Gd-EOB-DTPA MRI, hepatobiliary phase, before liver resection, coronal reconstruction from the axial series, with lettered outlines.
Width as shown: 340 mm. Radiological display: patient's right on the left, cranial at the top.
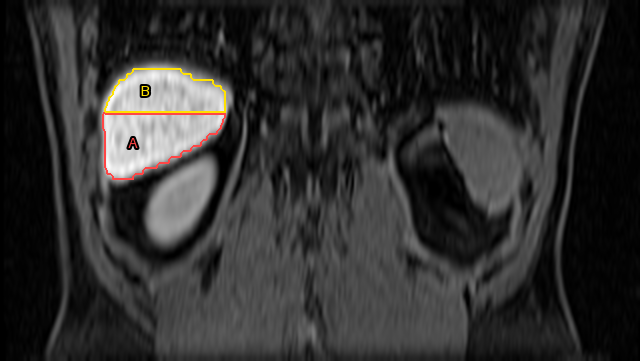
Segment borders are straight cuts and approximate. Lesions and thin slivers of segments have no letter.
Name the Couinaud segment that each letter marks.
A: segment VI
B: segment VII